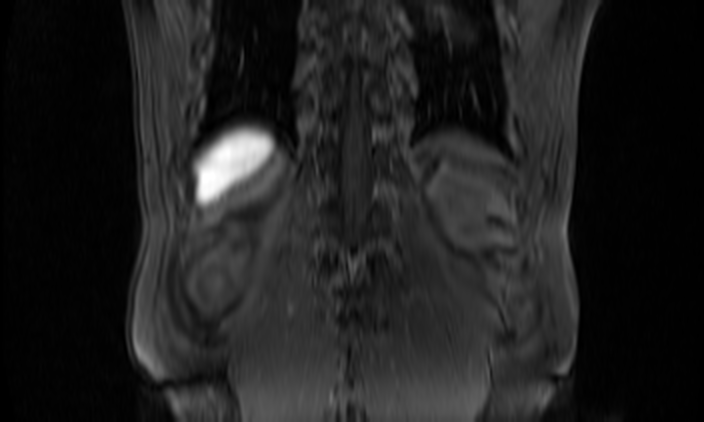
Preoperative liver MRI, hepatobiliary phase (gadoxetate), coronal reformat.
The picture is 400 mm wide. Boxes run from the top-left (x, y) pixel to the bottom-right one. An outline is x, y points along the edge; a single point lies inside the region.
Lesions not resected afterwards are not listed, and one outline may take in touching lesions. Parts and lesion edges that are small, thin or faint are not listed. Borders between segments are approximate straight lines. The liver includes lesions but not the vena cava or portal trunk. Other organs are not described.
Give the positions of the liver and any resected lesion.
The liver lies at outline 239,121 254,121 257,127 263,127 267,141 275,143 271,156 256,173 249,173 238,184 233,184 227,191 227,199 221,199 218,205 201,205 196,199 198,180 194,159 206,151 207,142 217,142 225,132 234,132.